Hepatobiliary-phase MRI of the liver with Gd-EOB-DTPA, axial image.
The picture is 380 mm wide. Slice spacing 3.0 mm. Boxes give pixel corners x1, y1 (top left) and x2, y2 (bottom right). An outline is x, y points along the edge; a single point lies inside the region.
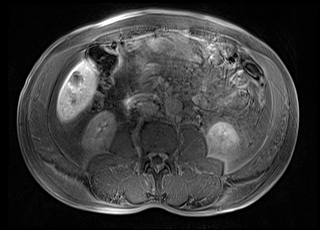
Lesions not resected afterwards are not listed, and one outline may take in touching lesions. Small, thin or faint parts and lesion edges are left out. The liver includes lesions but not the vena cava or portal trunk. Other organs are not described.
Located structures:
- Liver: x1=57 y1=61 x2=95 y2=120
- Right paraspinal muscle group: x1=92 y1=168 x2=152 y2=204
- Left paraspinal muscle group: x1=163 y1=173 x2=220 y2=206
This slice passes through no resected lesion.